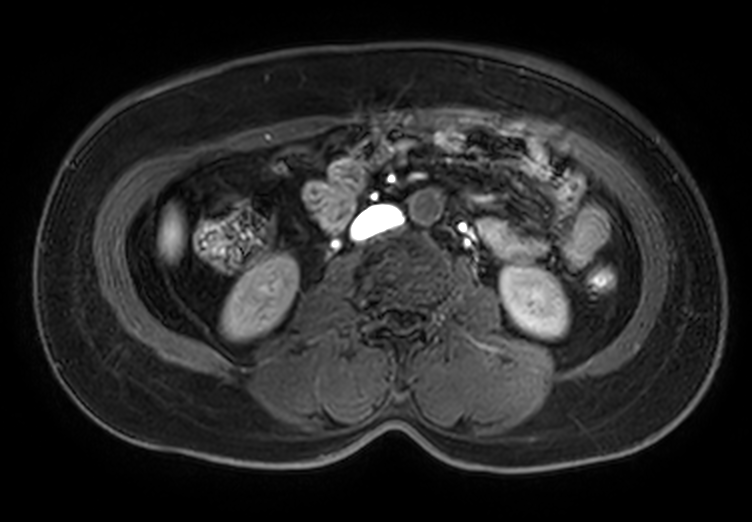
Gadoxetic acid (Gd-EOB-DTPA) enhanced liver MRI, hepatobiliary phase, axial image.
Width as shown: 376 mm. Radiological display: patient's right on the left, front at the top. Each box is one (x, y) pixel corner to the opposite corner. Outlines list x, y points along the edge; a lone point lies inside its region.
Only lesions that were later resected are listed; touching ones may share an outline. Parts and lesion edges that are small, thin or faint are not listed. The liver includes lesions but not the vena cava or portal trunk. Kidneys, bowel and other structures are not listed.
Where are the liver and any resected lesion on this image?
The liver lies at (162, 214) to (179, 251).
No resected lesion lies on this slice.